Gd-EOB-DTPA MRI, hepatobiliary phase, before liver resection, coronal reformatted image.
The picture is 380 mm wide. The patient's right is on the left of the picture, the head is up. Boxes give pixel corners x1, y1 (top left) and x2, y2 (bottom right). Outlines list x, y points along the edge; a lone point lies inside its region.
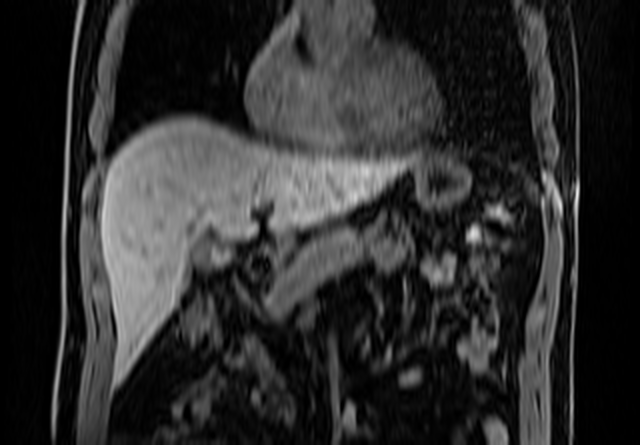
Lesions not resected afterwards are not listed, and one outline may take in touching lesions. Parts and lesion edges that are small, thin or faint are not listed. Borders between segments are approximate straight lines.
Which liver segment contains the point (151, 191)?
Segment VIII.
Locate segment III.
Outline 271,212 342,212 343,216 325,216 323,221 315,221 312,227 290,227 288,232 273,232.
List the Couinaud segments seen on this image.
Segments II, III, IV, V and VIII.
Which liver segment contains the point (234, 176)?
Segment IV.
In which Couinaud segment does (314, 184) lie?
Segment II.
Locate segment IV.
Outline 197,121 212,121 214,126 234,131 245,142 269,147 271,152 286,152 289,157 276,202 265,201 251,208 249,216 257,228 252,237 221,237 219,232 202,232 198,226.